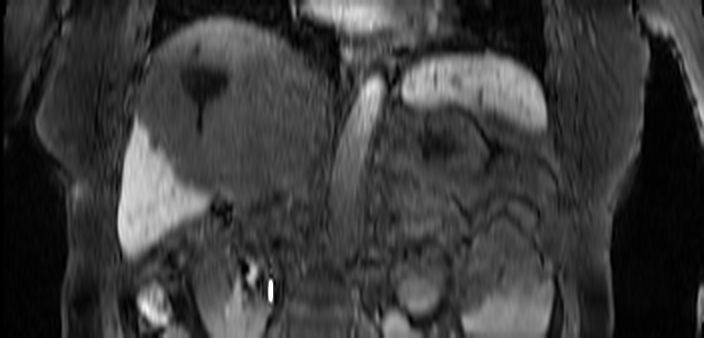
Gd-EOB-DTPA MRI, hepatobiliary phase, before liver resection, coronal reformat.
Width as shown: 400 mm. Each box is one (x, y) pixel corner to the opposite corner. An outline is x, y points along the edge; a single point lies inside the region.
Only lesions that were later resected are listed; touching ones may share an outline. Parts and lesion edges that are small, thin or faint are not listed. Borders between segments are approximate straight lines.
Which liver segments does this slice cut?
Segments II, VI and VII.
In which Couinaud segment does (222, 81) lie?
Segment VII.
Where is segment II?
Outline 445,53 496,53 499,58 520,63 539,85 545,101 545,130 527,131 510,115 483,105 480,99 435,99 432,105 415,105 412,99 405,99 402,85 408,70.
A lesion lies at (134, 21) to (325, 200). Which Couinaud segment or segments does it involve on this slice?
Segment VII, extending into segment VI.
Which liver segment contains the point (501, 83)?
Segment II.
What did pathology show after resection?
Hepatic hemangioma.